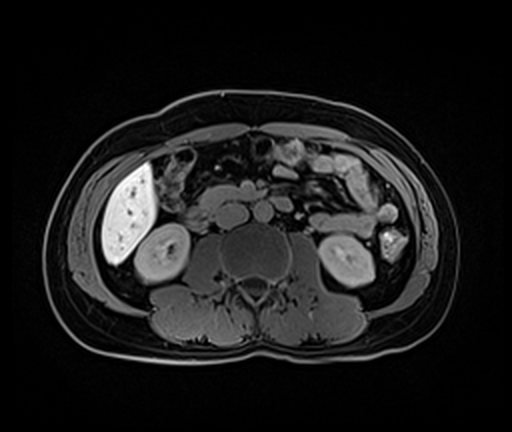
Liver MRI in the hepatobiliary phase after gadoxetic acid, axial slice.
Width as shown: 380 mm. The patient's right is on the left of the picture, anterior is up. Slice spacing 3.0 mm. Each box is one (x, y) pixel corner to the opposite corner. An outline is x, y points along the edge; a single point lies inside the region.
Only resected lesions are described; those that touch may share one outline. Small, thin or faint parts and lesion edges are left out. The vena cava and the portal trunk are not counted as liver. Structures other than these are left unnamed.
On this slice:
- Liver: (102, 164) to (155, 263)
- Right paraspinal muscle group: (150, 298) to (253, 345)
- Left paraspinal muscle group: (258, 304) to (367, 345)
This slice passes through no resected lesion.